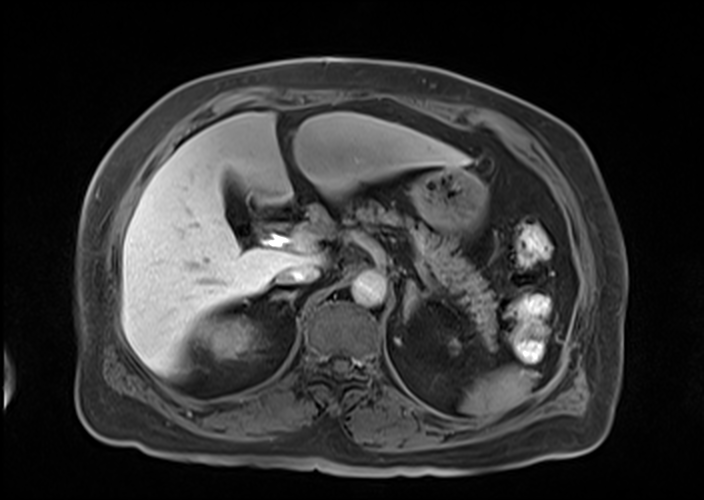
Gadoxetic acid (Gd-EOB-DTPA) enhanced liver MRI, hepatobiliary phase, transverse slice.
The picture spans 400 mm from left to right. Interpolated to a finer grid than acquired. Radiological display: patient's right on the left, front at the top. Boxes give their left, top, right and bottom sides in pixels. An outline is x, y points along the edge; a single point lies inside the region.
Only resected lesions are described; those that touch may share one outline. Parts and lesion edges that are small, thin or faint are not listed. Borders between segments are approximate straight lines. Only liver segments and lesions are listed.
{"Couinaud segment I": "outline (286, 254) (299, 254) (300, 256) (321, 256) (322, 258) (325, 258) (325, 265) (290, 267) (290, 262) (286, 259)", "Couinaud segment III": "outline (328, 112) (365, 114) (417, 130) (461, 150) (473, 161) (467, 165) (412, 167) (362, 181) (339, 193) (324, 193) (298, 163) (296, 130) (302, 122)", "Couinaud segment IV": "outline (240, 114) (275, 114) (275, 137) (293, 188) (287, 201) (264, 205) (252, 199) (240, 176) (231, 169) (222, 171) (204, 143) (200, 135) (202, 130)", "Couinaud segment V": "outline (196, 134) (201, 136) (223, 172) (225, 221) (239, 247) (275, 248) (285, 254) (289, 265) (277, 277) (122, 277) (126, 230) (144, 190) (156, 172)", "Couinaud segment VI": "outline (122, 278) (271, 279) (265, 291) (228, 299) (204, 313) (187, 332) (177, 371) (173, 375) (160, 375) (134, 353) (122, 329)"}